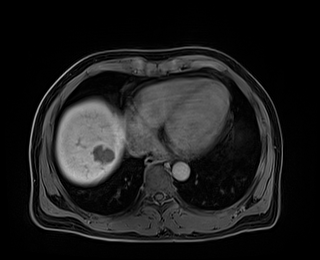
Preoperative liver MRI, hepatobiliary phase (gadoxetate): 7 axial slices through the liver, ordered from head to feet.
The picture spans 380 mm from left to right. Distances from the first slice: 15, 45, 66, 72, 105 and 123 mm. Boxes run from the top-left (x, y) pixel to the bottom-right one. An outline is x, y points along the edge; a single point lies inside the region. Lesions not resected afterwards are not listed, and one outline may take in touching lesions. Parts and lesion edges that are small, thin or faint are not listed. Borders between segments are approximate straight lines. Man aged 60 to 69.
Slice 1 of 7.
Seen here: segments 4, 7 and 8. Liver lesion at (90, 144) to (115, 166), located in segment 8, partly also segment 7, measuring 31 mm on this slice, darker than the surrounding parenchyma.
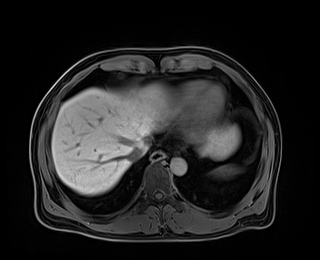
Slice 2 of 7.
Seen here: segments 1, 2, 4, 7 and 8.
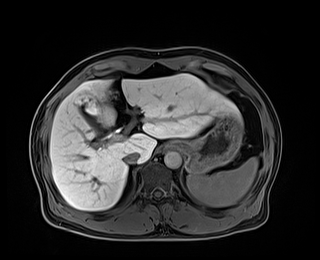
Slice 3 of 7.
Seen here: segments 1, 3, 4, 7 and 8.
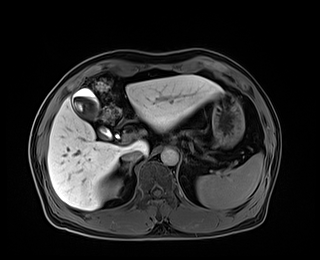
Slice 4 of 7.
Seen here: segments 1, 3, 5 and 6.
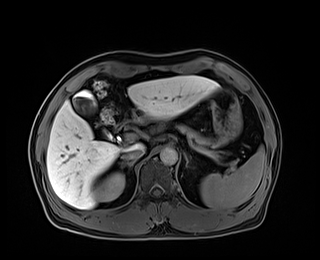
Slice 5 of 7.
Seen here: segments 1, 3, 5 and 6.
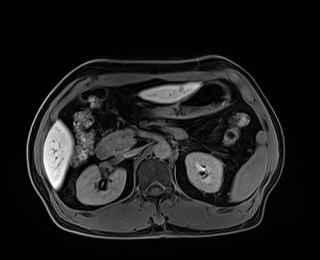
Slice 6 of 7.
Seen here: segments 3, 5 and 6.
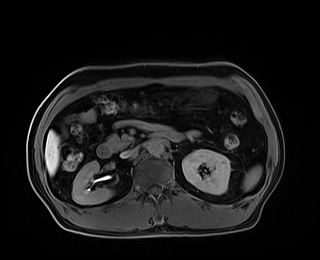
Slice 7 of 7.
Seen here: the liver.
Overall: liver lesion in segment 8, up to 31 mm across; later resected. Histology of the resected specimen: hepatocellular carcinoma. Pathology of the surrounding liver: fibrosis or cirrhosis.